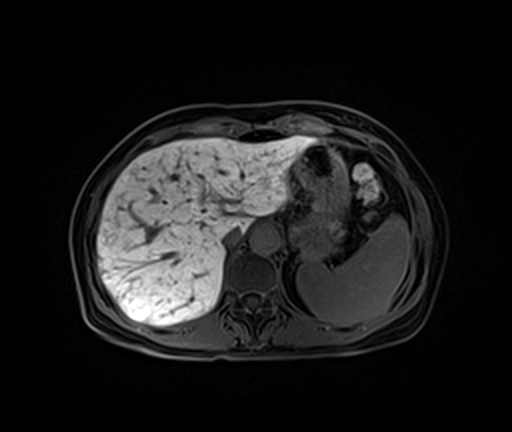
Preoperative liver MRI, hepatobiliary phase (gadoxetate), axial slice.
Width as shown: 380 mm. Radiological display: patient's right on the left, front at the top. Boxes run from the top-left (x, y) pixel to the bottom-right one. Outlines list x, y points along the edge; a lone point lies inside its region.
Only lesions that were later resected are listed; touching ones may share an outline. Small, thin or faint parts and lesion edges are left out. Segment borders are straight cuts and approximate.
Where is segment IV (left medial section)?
Outline 176,140 189,140 193,148 211,193 223,214 219,216 217,223 206,221 163,199 116,181 124,168 140,154.
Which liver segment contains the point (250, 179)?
Segment II (left lateral section, superior).
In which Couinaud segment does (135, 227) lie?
Segment VIII (right anterior section, superior).
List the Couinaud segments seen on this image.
Segments I, II, IV, VII and VIII.